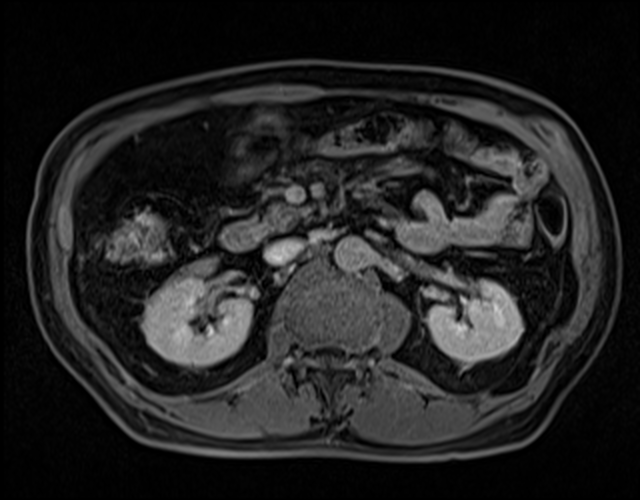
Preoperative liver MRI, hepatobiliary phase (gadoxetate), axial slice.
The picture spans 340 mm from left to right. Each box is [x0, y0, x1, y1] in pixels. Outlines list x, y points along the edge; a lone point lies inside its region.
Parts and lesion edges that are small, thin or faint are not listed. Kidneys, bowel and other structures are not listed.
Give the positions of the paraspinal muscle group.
The right paraspinal muscle group is seen at [174, 380, 321, 435]. The left paraspinal muscle group occupies [340, 378, 473, 441].